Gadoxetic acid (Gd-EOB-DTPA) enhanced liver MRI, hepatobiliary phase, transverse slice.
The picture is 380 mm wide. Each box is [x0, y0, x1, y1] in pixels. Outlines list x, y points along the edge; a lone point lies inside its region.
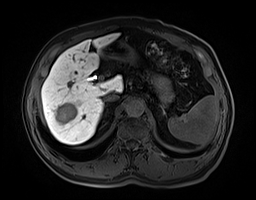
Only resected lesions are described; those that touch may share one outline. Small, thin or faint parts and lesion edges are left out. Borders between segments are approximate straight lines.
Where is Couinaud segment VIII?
Outline 60,56 70,62 94,86 100,85 104,93 95,99 44,109 42,101 42,87 48,77 53,65.
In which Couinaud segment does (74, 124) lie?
Couinaud segment VII.
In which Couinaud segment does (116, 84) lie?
Couinaud segment I.
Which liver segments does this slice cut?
Couinaud segments I, III, IV, VII and VIII.
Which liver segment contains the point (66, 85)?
Couinaud segment VIII.
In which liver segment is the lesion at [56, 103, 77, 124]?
Couinaud segment VII.
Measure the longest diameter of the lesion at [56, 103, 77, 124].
About 37 mm.
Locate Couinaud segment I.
Outline 117,75 121,75 122,85 123,86 122,90 121,91 110,90 107,92 104,92 101,86 101,84 114,78.